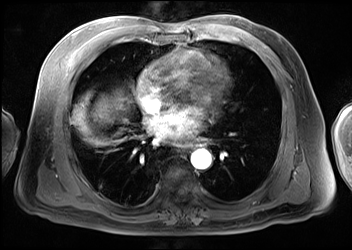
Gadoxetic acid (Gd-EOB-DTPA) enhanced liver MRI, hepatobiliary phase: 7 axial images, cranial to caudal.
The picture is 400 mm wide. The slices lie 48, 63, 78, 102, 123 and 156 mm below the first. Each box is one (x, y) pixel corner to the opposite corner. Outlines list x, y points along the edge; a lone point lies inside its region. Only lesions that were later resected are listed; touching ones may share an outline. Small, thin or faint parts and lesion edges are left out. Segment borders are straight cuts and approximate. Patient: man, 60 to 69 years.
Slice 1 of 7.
Shows segment 8.
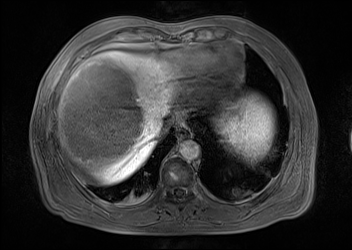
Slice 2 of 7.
Shows segments 2, 4, 7 and 8. Liver lesion at (61, 59) to (144, 166), located in segment 8, measuring 124 mm on this slice, hypointense relative to the liver.
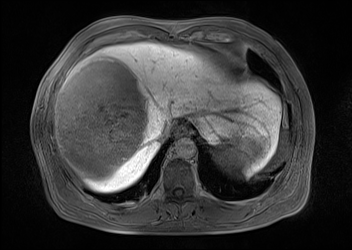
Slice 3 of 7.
Shows segments 2, 4, 7 and 8. Liver lesion at (57, 56) to (149, 180), in segment 8, 142 mm across on this slice, hypointense relative to the liver.
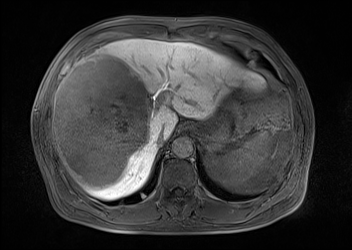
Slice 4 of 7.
Shows segments 1, 2, 4, 7 and 8. Liver lesion at (55, 52) to (150, 189), lying in segment 8, longest diameter 158 mm here, darker than the surrounding parenchyma.
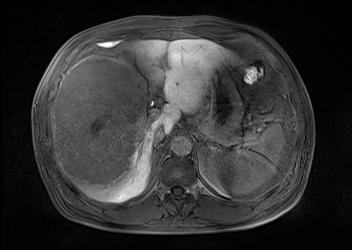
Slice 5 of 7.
Shows segments 1, 3, 4, 5 and 6. Liver lesion at (54, 55) to (146, 183), located in segment 5, longest diameter 147 mm here, hypointense to the surrounding liver.
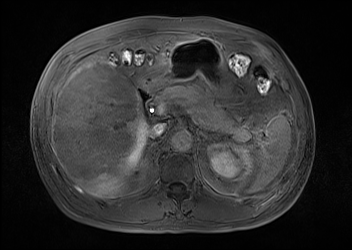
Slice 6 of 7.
Shows segments 5 and 6. Liver lesion at (54, 66) to (141, 183), in segment 5, longest diameter 135 mm here, hypointense to the surrounding liver.
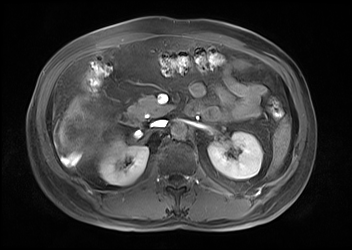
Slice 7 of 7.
Shows segment 5. Liver lesion at (56, 97) to (111, 170), lying in segment 5, measuring 86 mm on this slice.
Summary: liver lesion in segments 5 and 8, up to 158 mm across; later resected. Histology of the resected specimen: hepatocellular carcinoma.